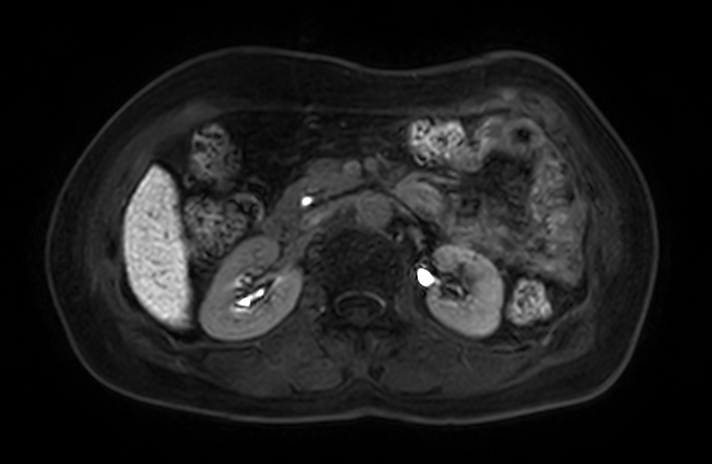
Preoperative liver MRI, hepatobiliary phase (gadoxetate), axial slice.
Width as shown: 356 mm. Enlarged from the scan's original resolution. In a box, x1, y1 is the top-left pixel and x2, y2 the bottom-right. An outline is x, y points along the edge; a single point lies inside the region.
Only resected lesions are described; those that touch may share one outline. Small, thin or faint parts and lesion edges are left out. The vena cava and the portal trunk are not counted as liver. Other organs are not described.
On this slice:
- Liver: x1=126 y1=168 x2=187 y2=323
- Right paraspinal musculature: x1=204 y1=334 x2=357 y2=395
- Left paraspinal musculature: x1=376 y1=336 x2=521 y2=389
No lesion that was later resected is cut by this slice.